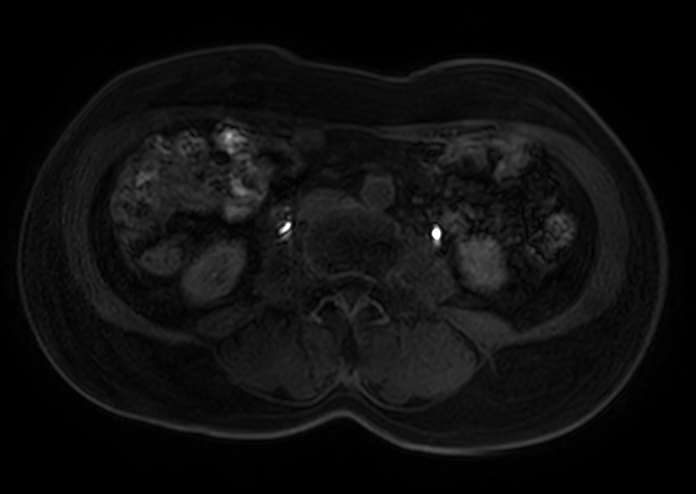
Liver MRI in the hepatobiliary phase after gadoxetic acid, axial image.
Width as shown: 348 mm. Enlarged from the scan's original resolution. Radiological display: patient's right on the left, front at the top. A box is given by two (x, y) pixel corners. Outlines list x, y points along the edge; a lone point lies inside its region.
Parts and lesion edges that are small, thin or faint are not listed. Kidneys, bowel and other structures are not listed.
{"right paraspinal muscle group (erector spinae)": "(222, 308)-(333, 397)", "left paraspinal muscle group (erector spinae)": "(370, 322)-(473, 403)"}